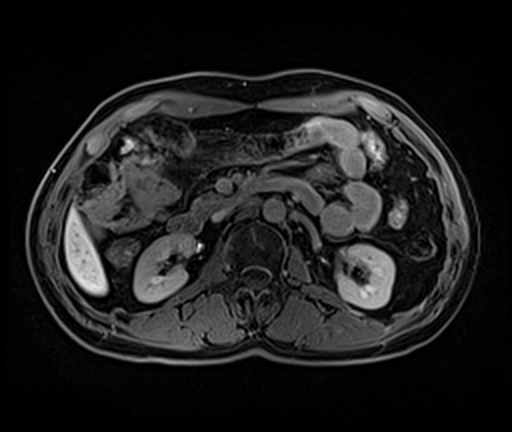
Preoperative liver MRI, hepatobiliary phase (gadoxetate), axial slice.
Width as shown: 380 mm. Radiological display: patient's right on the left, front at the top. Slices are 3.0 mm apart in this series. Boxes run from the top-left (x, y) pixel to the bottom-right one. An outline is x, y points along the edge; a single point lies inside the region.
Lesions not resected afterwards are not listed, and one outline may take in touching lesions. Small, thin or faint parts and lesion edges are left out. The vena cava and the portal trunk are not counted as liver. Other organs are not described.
{"liver": "(66, 210) to (107, 293)", "back muscle group (paraspinal)": "(132, 294) to (247, 347) and (258, 304) to (279, 325) and (266, 298) to (379, 347)"}
No resected lesion lies on this slice.